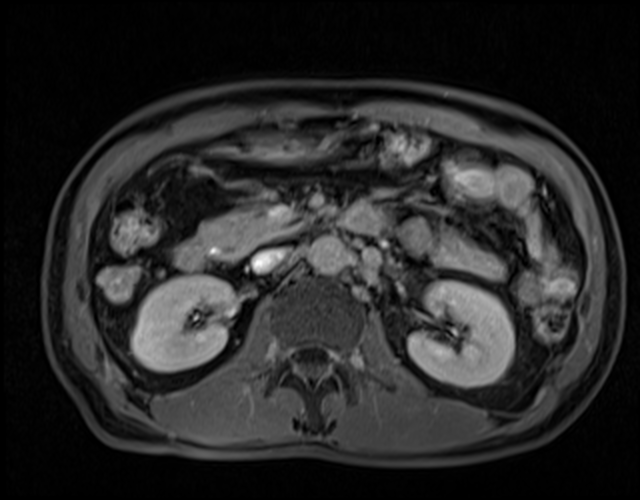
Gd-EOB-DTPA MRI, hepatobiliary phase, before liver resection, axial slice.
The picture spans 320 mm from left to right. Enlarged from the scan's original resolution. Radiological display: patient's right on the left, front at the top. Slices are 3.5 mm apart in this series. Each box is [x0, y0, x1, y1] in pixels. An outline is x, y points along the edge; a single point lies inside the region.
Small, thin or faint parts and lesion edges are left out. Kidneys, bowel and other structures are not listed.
On this slice:
- Right paraspinal muscle group: outline 236,380 263,380 268,392 280,388 299,392 305,406 305,419 295,422 299,435 275,441 236,439 204,443 176,433 152,413 156,398 171,398
- Left paraspinal muscle group: outline 364,386 399,390 406,396 469,408 485,420 485,427 431,449 346,447 330,437 332,426 326,423 322,404 330,392 343,392 353,398 358,388